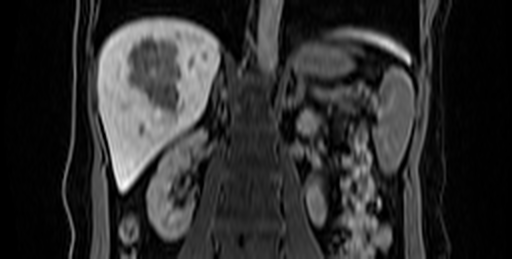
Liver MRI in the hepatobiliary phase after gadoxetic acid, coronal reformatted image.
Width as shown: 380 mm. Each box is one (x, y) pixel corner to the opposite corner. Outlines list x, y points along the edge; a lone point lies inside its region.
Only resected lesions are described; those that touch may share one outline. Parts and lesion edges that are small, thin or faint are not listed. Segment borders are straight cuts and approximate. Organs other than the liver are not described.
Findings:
- Segment II: outline 343,28 364,28 366,32 378,32 380,36 388,36 397,47 385,48 383,44 373,44 370,39 360,39 358,35 338,35
- Segment VI: outline 99,73 213,73 207,99 197,120 183,128 176,137 166,141 145,163 127,189 118,189 112,154 100,112
- Segment VII: outline 143,16 172,16 174,20 186,20 188,24 204,28 217,41 219,59 215,71 100,72 100,57 108,37 117,32 123,24 131,24 133,20 141,20
- Lesion: outline 139,32 154,32 156,40 176,40 181,49 175,57 183,78 177,82 183,94 179,116 152,116 158,110 150,108 146,100 135,100 136,94 128,87 130,61 126,53 140,39; located in segments VI and VII; measuring 69 mm on this slice; hypointense relative to the liver